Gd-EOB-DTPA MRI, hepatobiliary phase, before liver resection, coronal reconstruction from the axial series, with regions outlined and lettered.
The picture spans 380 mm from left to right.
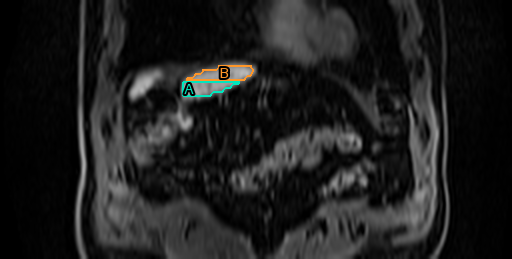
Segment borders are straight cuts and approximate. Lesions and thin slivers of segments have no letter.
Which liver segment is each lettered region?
A: S3
B: S2